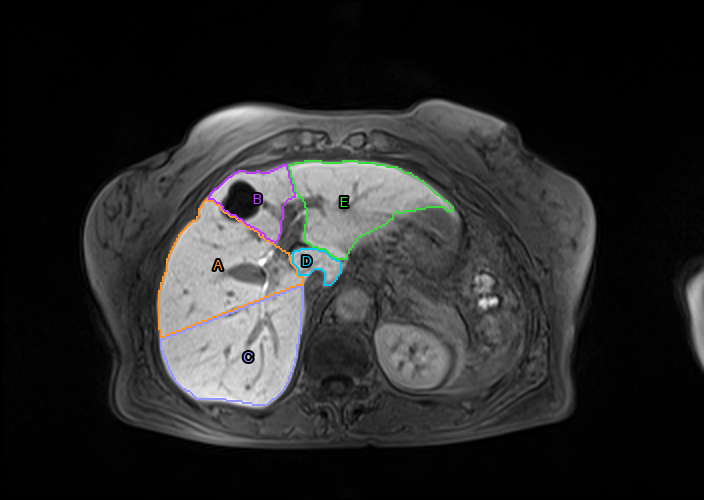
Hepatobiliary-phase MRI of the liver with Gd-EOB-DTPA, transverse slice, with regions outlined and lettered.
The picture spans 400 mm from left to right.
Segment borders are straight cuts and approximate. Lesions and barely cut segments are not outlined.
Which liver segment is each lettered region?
A: segment VIII
B: segment IV
C: segment VII
D: segment I
E: segment III